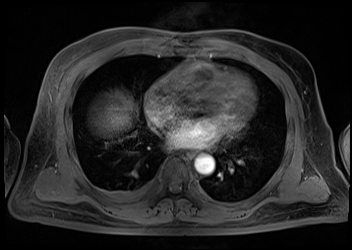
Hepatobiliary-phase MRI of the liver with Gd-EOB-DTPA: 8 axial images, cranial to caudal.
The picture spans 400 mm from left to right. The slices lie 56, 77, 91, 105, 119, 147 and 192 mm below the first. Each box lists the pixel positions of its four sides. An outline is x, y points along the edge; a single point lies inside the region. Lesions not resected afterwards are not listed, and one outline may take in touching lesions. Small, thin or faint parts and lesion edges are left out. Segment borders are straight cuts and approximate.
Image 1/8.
Seen here: Couinaud segment VII.
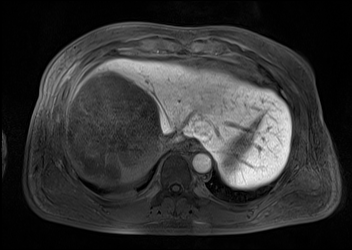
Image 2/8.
Seen here: the liver. Lesion at left=66, top=70, right=162, bottom=182, measuring 130 mm on this slice, hypointense to the surrounding liver.
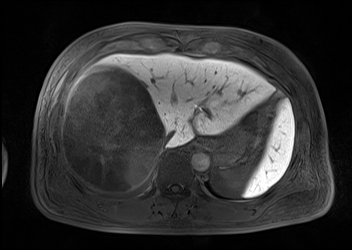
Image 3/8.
Seen here: the liver. Lesion at left=62, top=64, right=166, bottom=194, measuring 152 mm on this slice, hypointense relative to the liver.
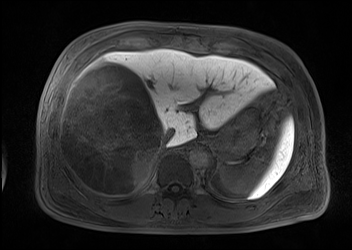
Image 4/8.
Seen here: the liver. Lesion at left=60, top=62, right=164, bottom=197, 155 mm across on this slice, hypointense relative to the liver.
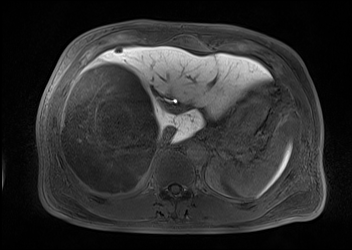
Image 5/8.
Seen here: the liver. Lesion at left=59, top=62, right=161, bottom=194, 152 mm across on this slice, hypointense to the surrounding liver.
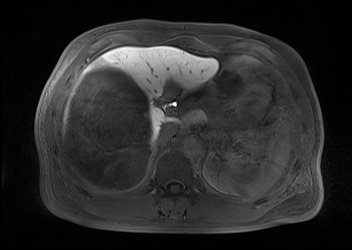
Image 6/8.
Seen here: the liver. Lesion at left=64, top=64, right=155, bottom=192, measuring 149 mm on this slice, hypointense relative to the liver.
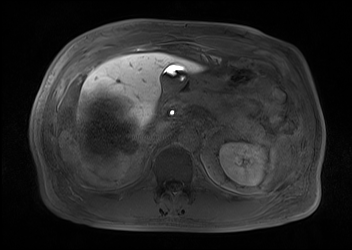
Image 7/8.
Seen here: the liver. Lesion at left=75, top=82, right=139, bottom=177, measuring 110 mm on this slice, darker than the surrounding parenchyma.
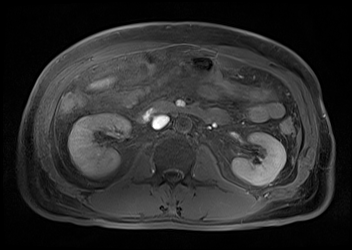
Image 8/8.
Seen here: Couinaud segment VI.
Impression: lesion, up to 156 mm across; later resected. Pathology result on record: hepatocellular carcinoma.